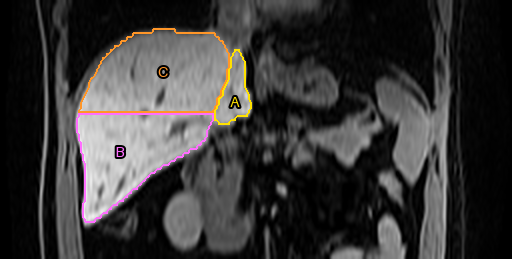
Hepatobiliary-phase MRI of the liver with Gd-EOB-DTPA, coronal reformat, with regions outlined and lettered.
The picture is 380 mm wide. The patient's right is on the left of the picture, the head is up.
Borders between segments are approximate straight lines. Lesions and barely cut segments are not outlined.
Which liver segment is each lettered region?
A: S1
B: S5
C: S8